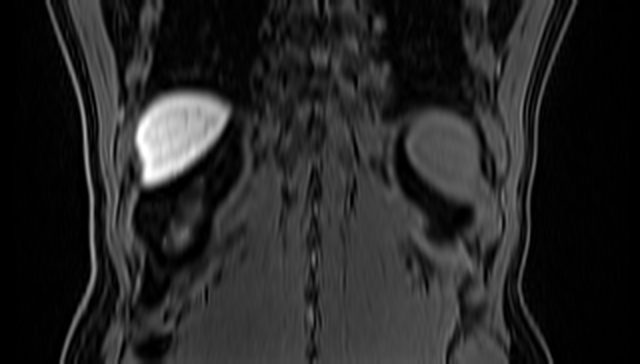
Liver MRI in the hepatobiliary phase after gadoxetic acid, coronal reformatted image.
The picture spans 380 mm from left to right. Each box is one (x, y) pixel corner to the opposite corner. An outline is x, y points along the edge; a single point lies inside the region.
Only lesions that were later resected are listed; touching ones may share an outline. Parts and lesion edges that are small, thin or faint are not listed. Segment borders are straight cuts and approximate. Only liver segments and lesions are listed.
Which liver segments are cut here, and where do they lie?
Segment 6 is seen at (166, 150). Segment 7 lies at (174, 110).